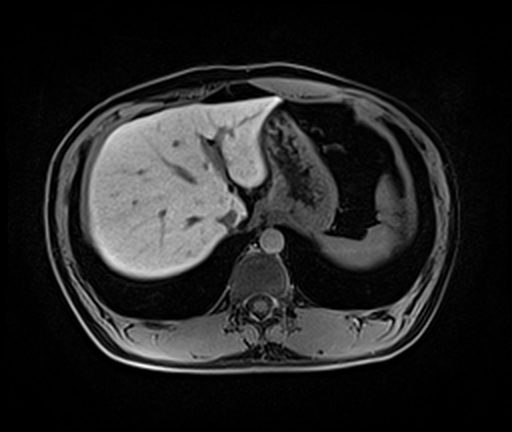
Gadoxetic acid (Gd-EOB-DTPA) enhanced liver MRI, hepatobiliary phase, axial slice.
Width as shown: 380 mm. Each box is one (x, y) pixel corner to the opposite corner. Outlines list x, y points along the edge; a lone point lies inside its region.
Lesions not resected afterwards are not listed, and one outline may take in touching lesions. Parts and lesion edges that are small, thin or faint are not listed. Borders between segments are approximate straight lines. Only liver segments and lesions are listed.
{"S1": "outline 230,192 232,194 237,194 245,206 245,215 239,219 235,211 226,209 224,200", "S3": "outline 270,96 277,98 277,103 265,114 257,132 257,147 263,162 263,179 255,185 246,187 234,181 228,173 226,158 222,153 222,142 212,131 212,122 206,106", "S4": "outline 190,104 205,104 207,108 213,137 204,137 201,147 211,165 223,176 227,184 229,193 225,199 220,199 187,173 120,129 120,126 138,118", "S7": "outline 198,218 219,218 225,233 203,259 181,271 159,277 128,275 112,267 96,247 90,231 90,224", "S8": "outline 118,128 223,200 227,211 221,217 90,223 88,196 92,168 104,142"}
This slice passes through no resected lesion.